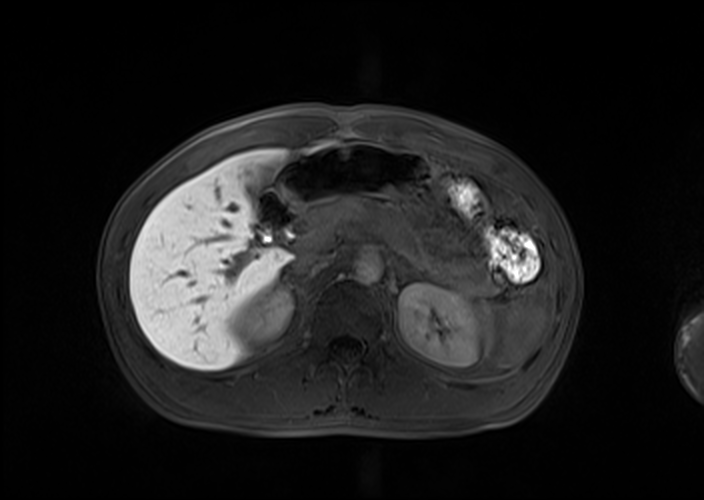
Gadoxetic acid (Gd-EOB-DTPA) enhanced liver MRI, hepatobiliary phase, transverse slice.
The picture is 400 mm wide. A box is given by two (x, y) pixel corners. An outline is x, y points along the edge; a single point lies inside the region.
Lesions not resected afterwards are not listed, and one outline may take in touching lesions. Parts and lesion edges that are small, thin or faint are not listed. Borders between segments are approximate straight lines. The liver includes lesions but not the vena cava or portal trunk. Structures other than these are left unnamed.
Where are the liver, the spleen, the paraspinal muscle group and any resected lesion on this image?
The liver is seen at (130, 148)-(293, 371). The spleen is seen at (496, 304)-(545, 367). The right paraspinal muscle group lies at (282, 392). Left paraspinal muscle group: (402, 396).
This slice passes through no resected lesion.